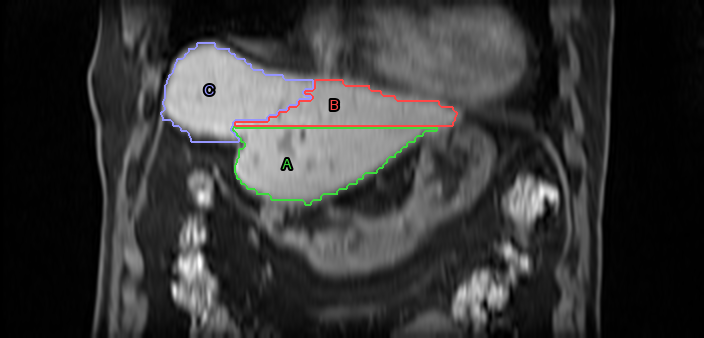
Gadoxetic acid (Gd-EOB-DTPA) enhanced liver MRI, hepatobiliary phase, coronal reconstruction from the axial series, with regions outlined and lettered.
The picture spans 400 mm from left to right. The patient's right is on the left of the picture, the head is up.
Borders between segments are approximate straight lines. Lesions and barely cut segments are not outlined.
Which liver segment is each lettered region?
A: segment III
B: segment II
C: segment IV